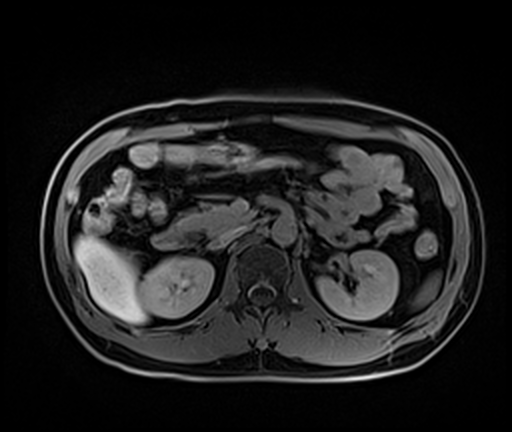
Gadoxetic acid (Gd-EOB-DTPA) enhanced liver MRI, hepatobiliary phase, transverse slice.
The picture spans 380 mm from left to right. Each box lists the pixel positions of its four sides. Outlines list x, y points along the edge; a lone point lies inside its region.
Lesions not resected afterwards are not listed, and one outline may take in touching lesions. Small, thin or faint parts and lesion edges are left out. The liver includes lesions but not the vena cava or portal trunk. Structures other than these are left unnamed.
Findings:
- Liver: outline (84, 236) (97, 238) (102, 244) (113, 248) (120, 258) (133, 264) (137, 272) (133, 278) (133, 293) (149, 319) (130, 323) (100, 309) (94, 303) (90, 295) (88, 272) (74, 255) (76, 242)
- Spleen: outline (434, 270) (437, 270) (439, 272) (439, 283) (437, 284) (437, 293) (429, 301) (426, 301) (423, 305) (418, 305) (416, 303) (416, 298) (418, 297) (418, 294) (422, 291) (422, 288) (424, 287) (424, 282) (428, 279) (428, 276)
- Right back muscle group (paraspinal): outline (228, 310) (238, 322) (246, 316) (257, 322) (257, 339) (252, 341) (249, 344) (251, 347) (243, 353) (224, 355) (209, 361) (184, 361) (148, 349) (138, 339) (187, 336)
- Left back muscle group (paraspinal): left=268, top=312, right=379, bottom=363
This slice passes through no resected lesion.